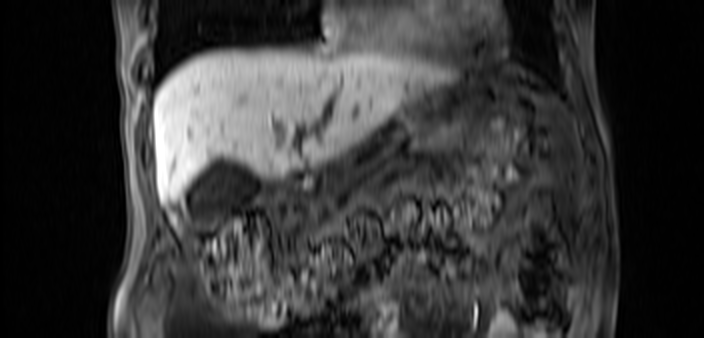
Liver MRI in the hepatobiliary phase after gadoxetic acid, coronal reconstruction from the axial series.
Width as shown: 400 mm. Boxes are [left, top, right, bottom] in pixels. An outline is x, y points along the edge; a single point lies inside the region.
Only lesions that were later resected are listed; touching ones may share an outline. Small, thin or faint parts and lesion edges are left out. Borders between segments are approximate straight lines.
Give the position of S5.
[154, 132, 225, 205].
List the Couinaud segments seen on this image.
S2, S3, S4, S5 and S8.
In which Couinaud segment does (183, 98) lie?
S8.